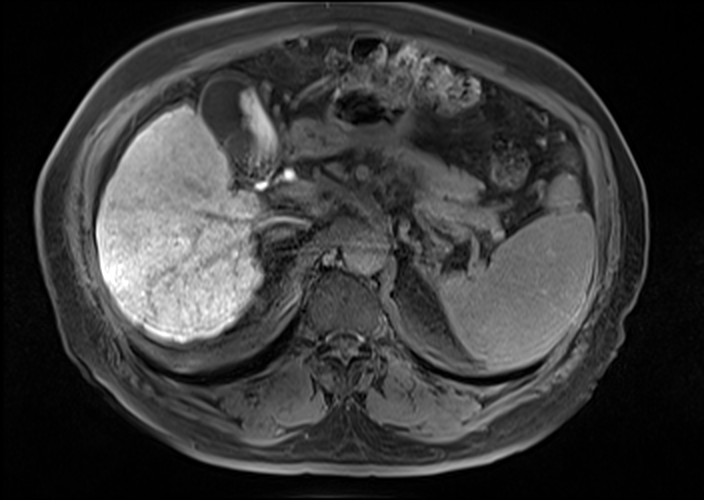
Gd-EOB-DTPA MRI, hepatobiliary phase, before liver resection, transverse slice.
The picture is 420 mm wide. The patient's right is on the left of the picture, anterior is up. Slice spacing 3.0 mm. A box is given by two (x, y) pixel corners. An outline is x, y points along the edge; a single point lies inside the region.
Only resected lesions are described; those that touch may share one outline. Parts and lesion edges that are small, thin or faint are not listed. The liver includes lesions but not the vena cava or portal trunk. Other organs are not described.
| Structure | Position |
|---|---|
| liver | (96, 106)-(263, 343) |
| spleen | outline (562, 176) (575, 180) (577, 207) (587, 216) (593, 236) (575, 309) (535, 353) (507, 363) (476, 359) (456, 339) (438, 301) (436, 282) (450, 274) (487, 272) (512, 236) (556, 209) (550, 194) |
This slice passes through no resected lesion.